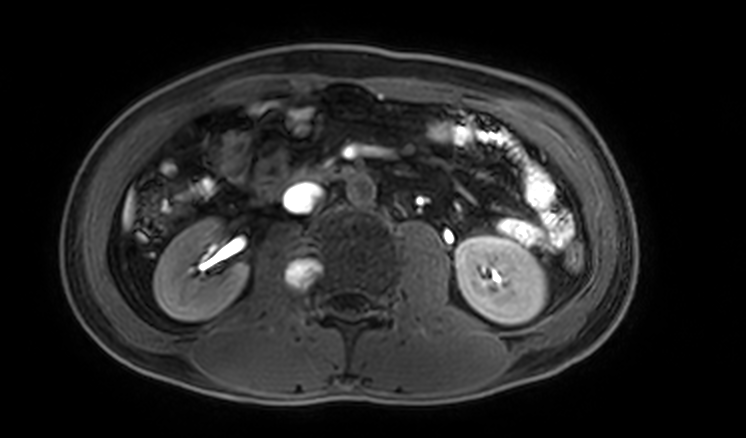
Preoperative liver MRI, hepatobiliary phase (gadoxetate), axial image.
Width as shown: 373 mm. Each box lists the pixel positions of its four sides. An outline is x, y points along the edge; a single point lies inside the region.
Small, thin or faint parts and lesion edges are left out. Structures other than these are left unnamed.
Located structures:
- Right paraspinal musculature: outline (282, 298) (287, 298) (302, 318) (313, 320) (320, 328) (339, 330) (339, 371) (327, 385) (299, 397) (266, 397) (224, 385) (192, 363) (190, 352) (194, 342) (220, 326) (251, 324) (273, 310)
- Left paraspinal musculature: outline (404, 298) (420, 314) (452, 330) (501, 338) (507, 350) (505, 369) (483, 385) (435, 395) (386, 395) (368, 389) (352, 371) (354, 340) (366, 328) (393, 326) (396, 302)